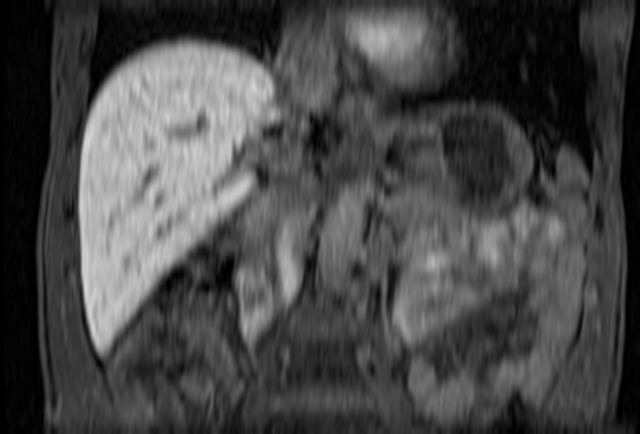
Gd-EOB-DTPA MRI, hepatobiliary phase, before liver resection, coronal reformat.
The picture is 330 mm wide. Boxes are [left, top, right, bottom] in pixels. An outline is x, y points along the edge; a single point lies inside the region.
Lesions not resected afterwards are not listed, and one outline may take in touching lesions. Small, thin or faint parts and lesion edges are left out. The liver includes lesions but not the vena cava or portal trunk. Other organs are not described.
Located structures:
- Liver: [76, 41, 281, 358]
- Spleen: [558, 149, 581, 182]
No resected lesion lies on this slice.